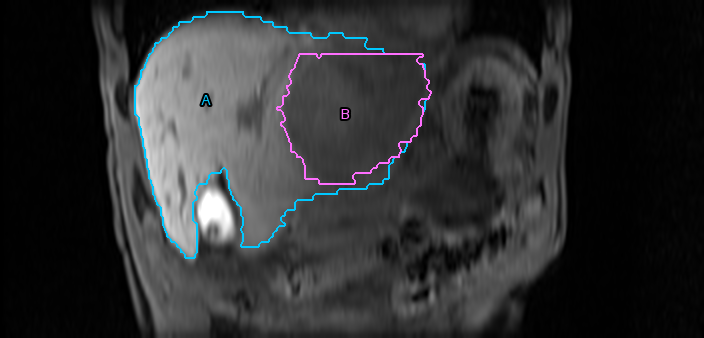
Hepatobiliary-phase MRI of the liver with Gd-EOB-DTPA, coronal reformat, with lettered outlines.
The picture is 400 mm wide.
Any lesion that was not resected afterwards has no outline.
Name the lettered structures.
A: liver
B: focal liver lesion (later resected)